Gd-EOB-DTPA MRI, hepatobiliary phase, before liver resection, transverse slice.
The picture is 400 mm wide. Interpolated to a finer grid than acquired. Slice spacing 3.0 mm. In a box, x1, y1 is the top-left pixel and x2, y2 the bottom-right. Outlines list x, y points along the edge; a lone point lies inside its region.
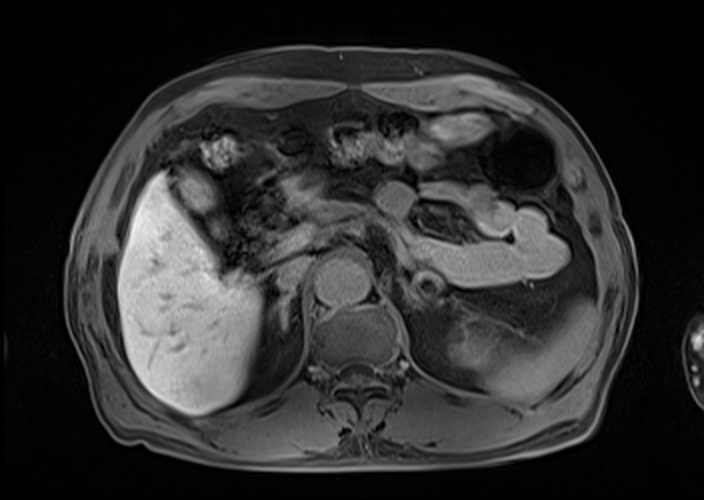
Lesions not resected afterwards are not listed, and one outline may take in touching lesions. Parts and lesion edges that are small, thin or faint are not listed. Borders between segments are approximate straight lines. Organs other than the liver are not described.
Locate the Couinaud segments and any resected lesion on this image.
Segment V lies at outline 158,172 165,172 165,191 173,207 209,252 215,275 222,282 235,280 255,295 122,327 118,274 138,204. Segment VI occupies outline 252,296 257,296 259,302 257,329 245,358 243,383 233,399 203,413 186,413 156,397 142,383 126,351 124,326.
No resected lesion lies on this slice.